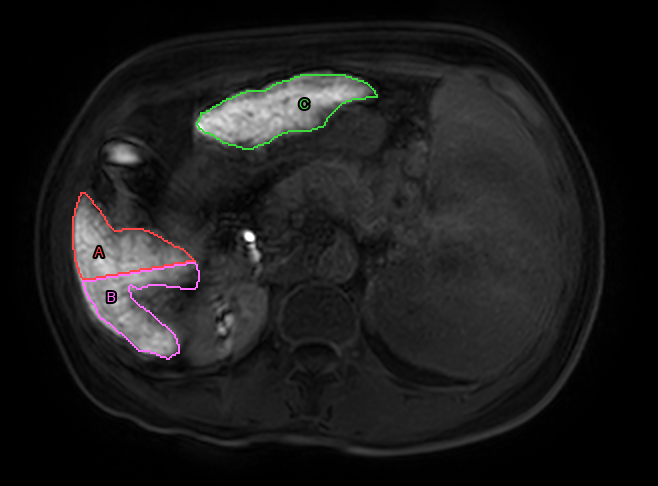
Hepatobiliary-phase MRI of the liver with Gd-EOB-DTPA, axial slice, with lettered outlines.
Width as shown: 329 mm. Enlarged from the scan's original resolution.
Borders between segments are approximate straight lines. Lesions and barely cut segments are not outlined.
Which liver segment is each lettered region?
A: segment 5
B: segment 6
C: segment 3